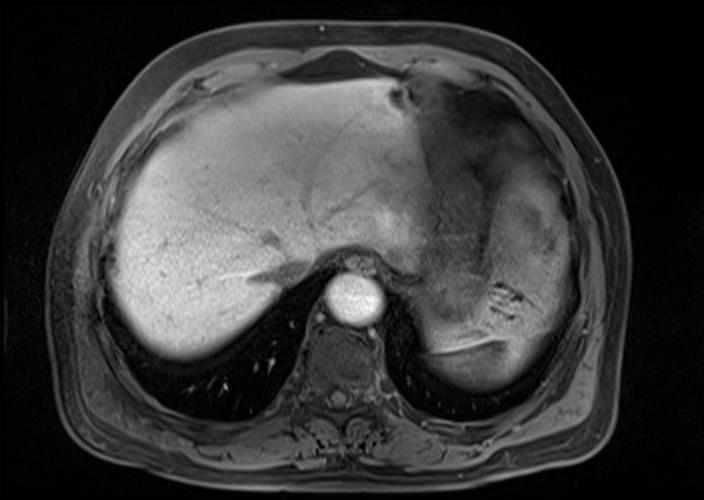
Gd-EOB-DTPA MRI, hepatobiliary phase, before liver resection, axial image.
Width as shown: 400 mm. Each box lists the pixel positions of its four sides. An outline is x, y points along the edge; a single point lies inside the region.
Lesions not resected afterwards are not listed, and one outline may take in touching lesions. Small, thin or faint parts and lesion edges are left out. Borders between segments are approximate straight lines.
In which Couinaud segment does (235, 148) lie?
Segment IV.
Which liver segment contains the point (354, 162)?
Segment II.
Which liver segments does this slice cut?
Segments II, IV, VII and VIII.